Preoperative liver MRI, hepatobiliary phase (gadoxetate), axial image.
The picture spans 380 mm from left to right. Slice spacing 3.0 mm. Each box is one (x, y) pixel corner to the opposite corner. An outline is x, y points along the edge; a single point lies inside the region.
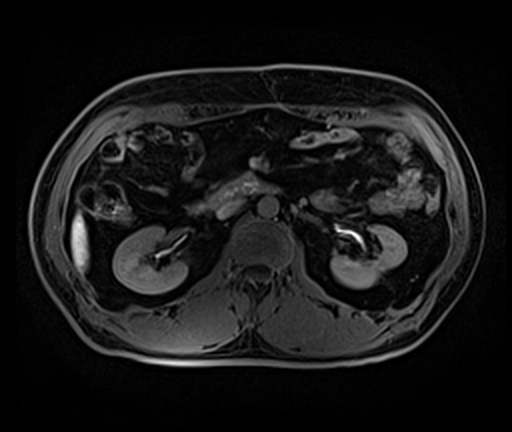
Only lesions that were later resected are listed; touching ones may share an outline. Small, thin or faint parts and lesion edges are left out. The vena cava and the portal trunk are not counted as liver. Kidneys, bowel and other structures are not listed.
The liver lies at outline 78,216 81,218 81,221 83,222 83,229 85,230 85,251 87,252 85,263 81,267 76,265 74,250 72,249 72,226 74,225 74,220. The right paraspinal muscle group is seen at outline 216,286 236,298 251,294 251,311 243,319 237,318 239,331 219,341 206,343 201,349 178,349 144,341 128,327 132,318 148,314 161,316 162,312 177,324 176,314 188,298. The left paraspinal muscle group is seen at outline 294,284 316,308 327,310 336,320 340,310 347,310 352,318 369,316 375,333 353,347 323,355 276,345 262,333 260,312 268,298 283,302 284,288.
No lesion that was later resected is cut by this slice.